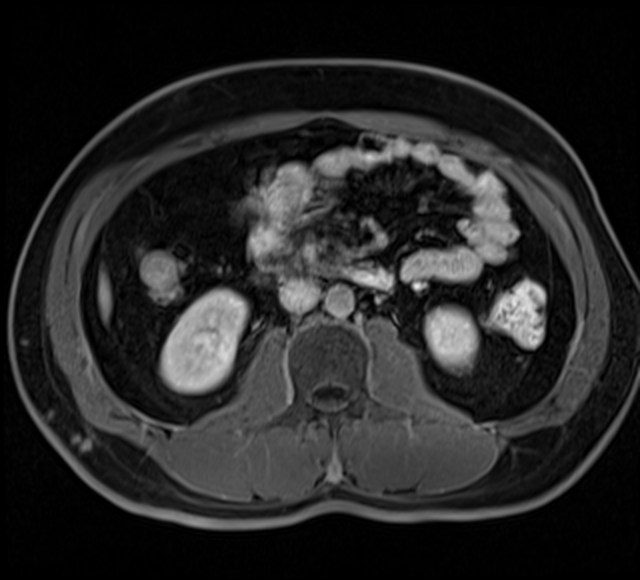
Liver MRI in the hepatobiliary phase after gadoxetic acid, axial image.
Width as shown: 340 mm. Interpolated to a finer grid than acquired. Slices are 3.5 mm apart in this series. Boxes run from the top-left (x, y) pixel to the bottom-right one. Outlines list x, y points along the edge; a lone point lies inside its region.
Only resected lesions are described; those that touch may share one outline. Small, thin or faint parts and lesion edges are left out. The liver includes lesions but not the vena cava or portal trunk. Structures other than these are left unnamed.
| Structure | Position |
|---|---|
| right paraspinal musculature | (164, 430) to (327, 499) |
| left paraspinal musculature | (344, 420) to (493, 491) |